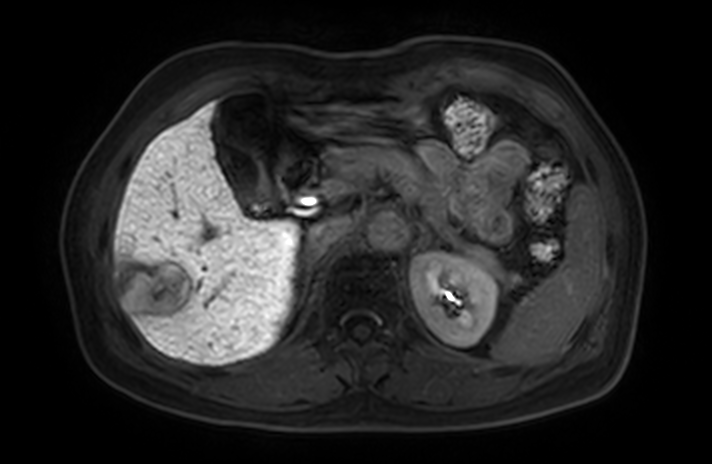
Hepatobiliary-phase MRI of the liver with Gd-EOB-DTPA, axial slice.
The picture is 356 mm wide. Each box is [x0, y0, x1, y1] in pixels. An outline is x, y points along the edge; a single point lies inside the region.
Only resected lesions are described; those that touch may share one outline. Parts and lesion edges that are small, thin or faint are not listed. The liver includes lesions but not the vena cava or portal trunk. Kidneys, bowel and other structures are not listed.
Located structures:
- Liver: [116, 106, 295, 363]
- Spleen: outline 574,188 585,188 595,196 601,230 595,293 571,335 555,351 529,363 506,363 496,357 496,342 508,318 530,290 556,275 566,259 568,202
- Right paraspinal musculature: outline 312,348 317,348 321,354 322,370 331,370 342,362 347,362 353,370 353,381 335,374 343,389 327,401 244,403 214,389 216,382 231,384 263,376
- Left paraspinal musculature: [374, 354, 517, 405]
- Liver lesion: [116, 260, 191, 315]; longest diameter 39 mm here; hypointense to the surrounding liver